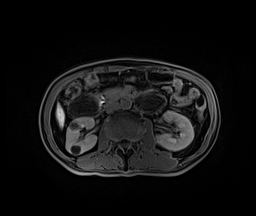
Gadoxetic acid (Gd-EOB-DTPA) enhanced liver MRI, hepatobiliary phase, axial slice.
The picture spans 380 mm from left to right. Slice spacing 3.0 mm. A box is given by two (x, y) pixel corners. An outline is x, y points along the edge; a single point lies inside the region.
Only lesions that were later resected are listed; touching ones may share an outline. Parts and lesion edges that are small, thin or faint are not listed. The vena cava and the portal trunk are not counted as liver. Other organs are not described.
The liver occupies outline (57, 103) (59, 103) (60, 104) (60, 106) (63, 111) (63, 113) (64, 114) (64, 116) (65, 117) (64, 118) (64, 121) (62, 124) (62, 129) (59, 127) (59, 126) (57, 123) (57, 118) (56, 117) (56, 109) (57, 108) (56, 104). The right paraspinal muscle group (erector spinae) occupies outline (105, 150) (111, 150) (121, 157) (122, 166) (118, 168) (103, 168) (101, 170) (85, 170) (77, 164) (77, 161) (79, 159) (95, 157). Left paraspinal muscle group (erector spinae): outline (141, 147) (145, 147) (146, 149) (150, 151) (154, 155) (158, 155) (163, 157) (175, 159) (177, 161) (177, 164) (172, 168) (135, 168) (134, 167) (131, 167) (130, 166) (130, 161) (132, 157).
No lesion that was later resected is cut by this slice.